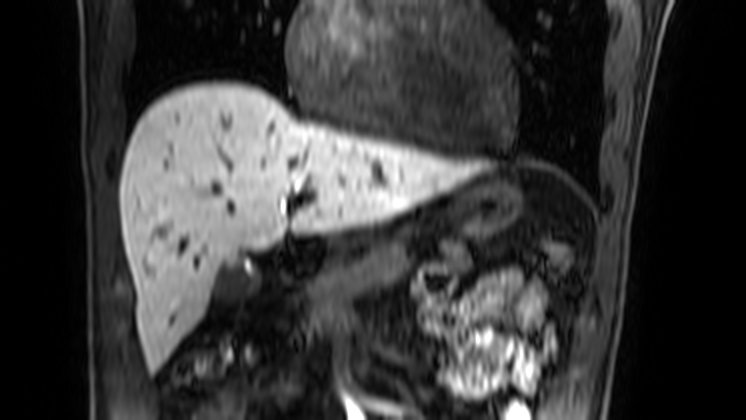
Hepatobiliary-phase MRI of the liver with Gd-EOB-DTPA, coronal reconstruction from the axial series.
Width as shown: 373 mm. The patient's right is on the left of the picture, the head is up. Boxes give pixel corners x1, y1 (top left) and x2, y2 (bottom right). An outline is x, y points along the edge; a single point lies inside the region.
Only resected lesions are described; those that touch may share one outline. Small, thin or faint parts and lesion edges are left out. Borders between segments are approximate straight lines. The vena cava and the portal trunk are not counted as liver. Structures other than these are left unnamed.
Located structures:
- Liver: outline 193,80 254,84 305,124 404,140 433,160 497,162 380,227 295,235 287,219 266,251 237,243 213,269 209,310 155,375 138,346 120,193 138,117 157,96
No lesion that was later resected is cut by this slice.